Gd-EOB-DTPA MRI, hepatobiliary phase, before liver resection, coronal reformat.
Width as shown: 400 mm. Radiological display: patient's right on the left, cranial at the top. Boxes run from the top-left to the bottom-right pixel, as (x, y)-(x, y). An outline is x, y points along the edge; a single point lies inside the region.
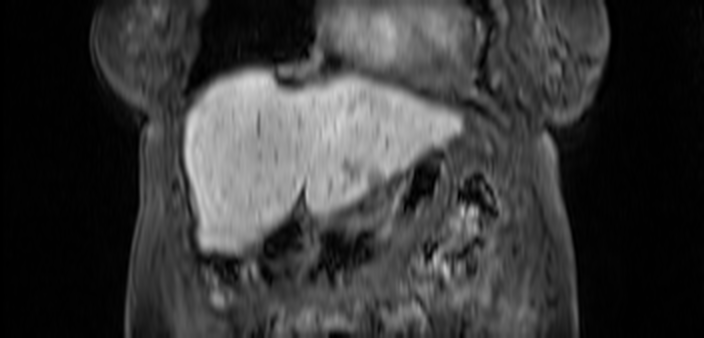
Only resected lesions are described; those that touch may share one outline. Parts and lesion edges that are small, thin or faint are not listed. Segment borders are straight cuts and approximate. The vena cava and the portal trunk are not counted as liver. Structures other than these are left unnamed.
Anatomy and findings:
- Liver: outline (253, 69) (272, 74) (283, 90) (324, 90) (329, 79) (366, 79) (383, 90) (410, 90) (431, 106) (458, 111) (463, 120) (446, 142) (425, 147) (402, 168) (393, 168) (392, 179) (373, 184) (328, 216) (312, 215) (304, 179) (285, 215) (252, 242) (205, 247) (202, 207) (184, 157) (186, 122) (195, 95)
This slice passes through no resected lesion.